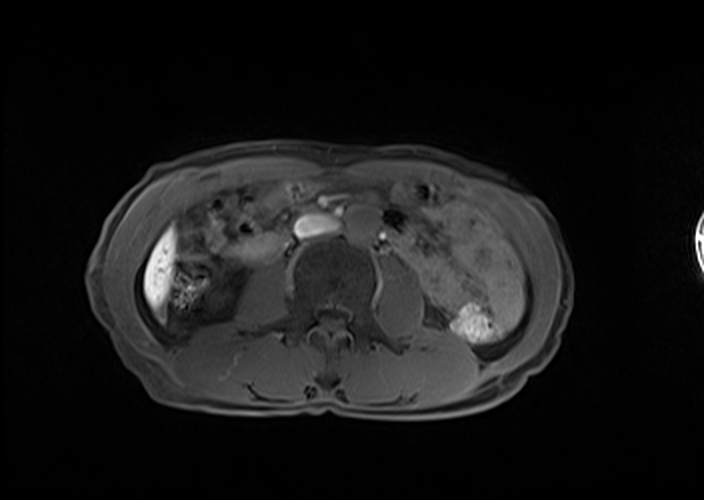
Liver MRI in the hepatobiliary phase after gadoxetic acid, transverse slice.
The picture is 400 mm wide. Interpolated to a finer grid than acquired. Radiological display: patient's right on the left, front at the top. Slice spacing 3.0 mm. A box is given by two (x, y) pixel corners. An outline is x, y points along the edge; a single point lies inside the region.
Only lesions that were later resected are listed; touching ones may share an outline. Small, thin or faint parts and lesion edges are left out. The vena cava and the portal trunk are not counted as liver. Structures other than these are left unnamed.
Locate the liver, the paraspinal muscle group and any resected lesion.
The liver lies at (144, 222)-(175, 309). The right paraspinal muscle group is seen at (178, 338)-(313, 401). The left paraspinal muscle group occupies (336, 344)-(469, 405).